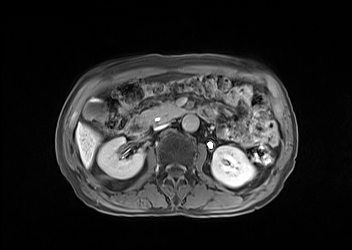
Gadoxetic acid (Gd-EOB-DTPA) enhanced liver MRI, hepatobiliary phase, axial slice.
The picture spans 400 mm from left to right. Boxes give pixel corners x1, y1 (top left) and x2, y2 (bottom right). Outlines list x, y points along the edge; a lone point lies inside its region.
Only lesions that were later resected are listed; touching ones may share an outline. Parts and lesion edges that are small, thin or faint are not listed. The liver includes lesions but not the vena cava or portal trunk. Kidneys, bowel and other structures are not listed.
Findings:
- Liver: outline 79,124 88,128 98,138 97,142 95,144 91,161 87,166 85,165 82,160 79,144 76,137 76,131
- Right paraspinal muscle group (erector spinae): outline 148,184 154,185 159,192 163,185 171,189 173,193 171,198 165,197 166,207 133,208 111,201 114,196 136,193
- Left paraspinal muscle group (erector spinae): outline 197,184 203,184 208,189 213,191 230,192 233,196 241,197 242,200 236,206 229,207 206,209 204,206 187,207 184,205 186,199 180,198 179,189 184,185 188,185 192,189
No resected lesion lies on this slice.